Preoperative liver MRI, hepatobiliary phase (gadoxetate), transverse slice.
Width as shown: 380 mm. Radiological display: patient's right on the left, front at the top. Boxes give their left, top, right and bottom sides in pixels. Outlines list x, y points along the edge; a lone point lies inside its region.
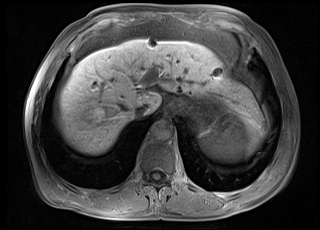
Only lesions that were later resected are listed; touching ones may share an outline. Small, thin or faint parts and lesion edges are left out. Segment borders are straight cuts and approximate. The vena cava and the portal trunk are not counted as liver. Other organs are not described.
{"liver": "outline (150, 37) (209, 50) (234, 82) (252, 93) (264, 134) (250, 128) (225, 98) (195, 94) (180, 86) (174, 91) (164, 88) (160, 66) (155, 65) (133, 85) (138, 94) (160, 95) (155, 110) (146, 113) (145, 104) (136, 106) (133, 117) (100, 153) (72, 146) (58, 120) (61, 93) (76, 65) (97, 51)", "spleen": "outline (235, 122) (240, 122) (244, 129) (244, 150) (241, 155) (241, 159) (239, 161) (231, 162) (214, 160) (201, 147) (199, 140) (207, 136) (220, 134) (222, 131) (229, 128)", "liver lesion": "outline (95, 107) (101, 107) (104, 109) (104, 119) (97, 126) (93, 127) (85, 122) (84, 114) (89, 109); in Couinaud segment VII; longest diameter 28 mm here"}